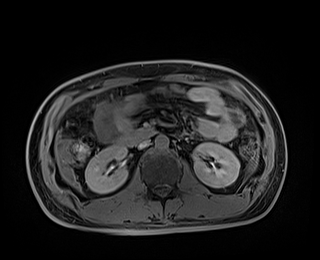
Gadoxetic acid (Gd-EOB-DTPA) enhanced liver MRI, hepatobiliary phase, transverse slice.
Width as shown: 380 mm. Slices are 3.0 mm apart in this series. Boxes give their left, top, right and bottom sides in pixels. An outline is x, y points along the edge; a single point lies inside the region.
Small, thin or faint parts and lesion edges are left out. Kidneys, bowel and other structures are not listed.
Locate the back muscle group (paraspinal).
The right back muscle group (paraspinal) is seen at left=83, top=198, right=160, bottom=223. The left back muscle group (paraspinal) is seen at left=167, top=195, right=246, bottom=219.